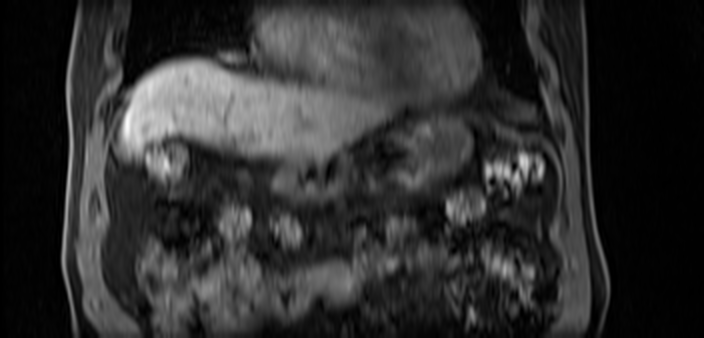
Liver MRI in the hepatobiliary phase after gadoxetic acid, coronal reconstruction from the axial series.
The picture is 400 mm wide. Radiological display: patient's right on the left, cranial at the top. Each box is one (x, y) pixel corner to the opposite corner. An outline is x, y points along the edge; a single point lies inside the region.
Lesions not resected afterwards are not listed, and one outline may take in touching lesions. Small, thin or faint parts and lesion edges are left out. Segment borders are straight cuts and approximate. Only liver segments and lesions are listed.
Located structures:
- Segment II: outline 251,89 268,90 271,95 346,95 349,100 382,100 383,104 375,109 393,114 383,115 381,120 369,120 353,141 336,153 240,152 240,133 246,130 246,101
- Segment III: outline 240,153 334,153 335,157 325,157 322,163 283,163 280,157 240,157
- Segment IV: outline 169,58 206,58 231,79 251,85 239,152 223,152 205,142 142,142 130,152 118,146 120,122 130,104 128,91 142,83 149,69